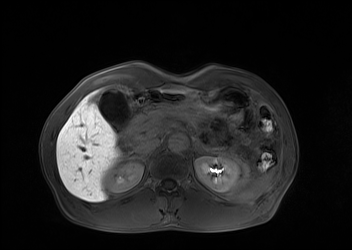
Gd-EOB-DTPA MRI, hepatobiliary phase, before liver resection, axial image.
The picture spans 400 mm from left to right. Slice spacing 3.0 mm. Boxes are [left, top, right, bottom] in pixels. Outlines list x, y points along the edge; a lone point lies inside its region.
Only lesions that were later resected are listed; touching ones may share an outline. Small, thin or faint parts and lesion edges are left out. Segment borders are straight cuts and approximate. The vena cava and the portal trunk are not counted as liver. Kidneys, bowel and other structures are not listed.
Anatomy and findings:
- Liver: outline 93,92 95,92 93,101 98,111 109,125 115,136 114,146 116,155 113,162 105,170 101,177 100,185 105,197 99,201 86,200 68,190 60,176 56,154 57,139 60,131 81,101
- Spleen: outline 270,170 272,170 272,175 268,183 253,196 242,200 231,198 233,194 236,194 241,189 255,182
- Right paraspinal muscle group: outline 148,191 150,191 152,202 162,197 166,203 165,208 160,210 161,218 153,223 143,226 119,226 100,222 95,216 94,212 97,209 119,207 132,198
- Left paraspinal muscle group: outline 188,193 215,201 216,203 224,206 252,204 253,209 247,216 231,222 230,224 195,225 181,219 177,215 177,210 172,206 172,200 174,198 181,198 185,202
No resected lesion lies on this slice.